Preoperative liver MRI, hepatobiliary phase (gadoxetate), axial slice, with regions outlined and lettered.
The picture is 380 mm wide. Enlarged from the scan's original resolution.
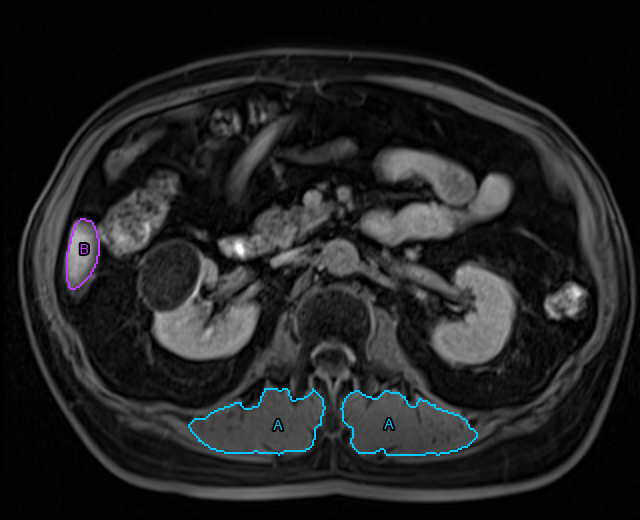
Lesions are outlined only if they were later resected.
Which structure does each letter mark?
A: paraspinal muscle group (erector spinae)
B: liver